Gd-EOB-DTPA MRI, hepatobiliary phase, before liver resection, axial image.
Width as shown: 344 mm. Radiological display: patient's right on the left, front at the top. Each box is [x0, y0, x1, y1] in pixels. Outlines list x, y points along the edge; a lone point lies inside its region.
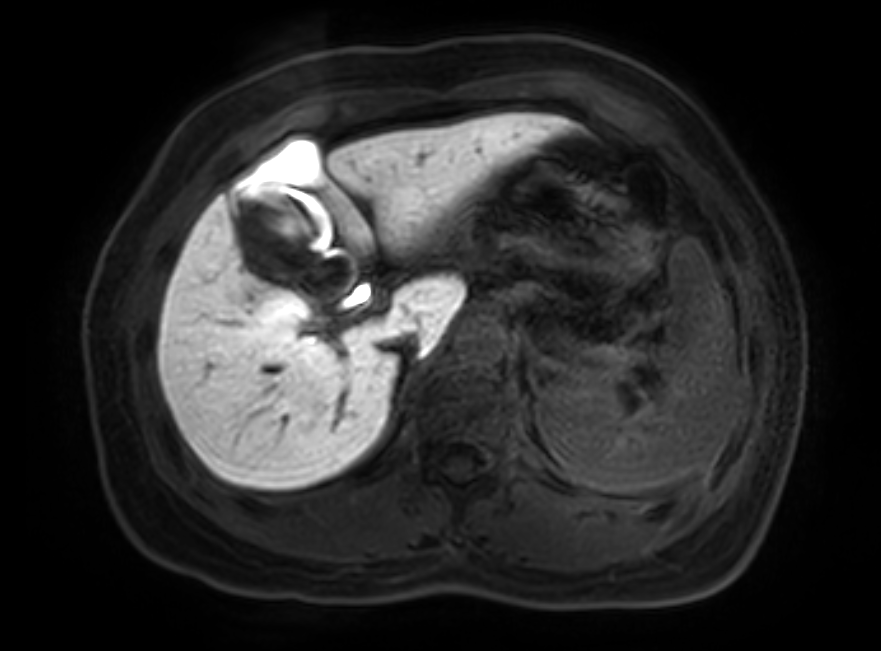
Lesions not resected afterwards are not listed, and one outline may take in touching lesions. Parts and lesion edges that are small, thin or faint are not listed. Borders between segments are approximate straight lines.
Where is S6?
Outline 376,348 394,362 378,434 347,464 303,485 258,487 216,473 184,436 165,392.
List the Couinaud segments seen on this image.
S1, S3, S4, S5 and S6.
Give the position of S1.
[380, 276, 464, 357].
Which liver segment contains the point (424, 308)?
S1.